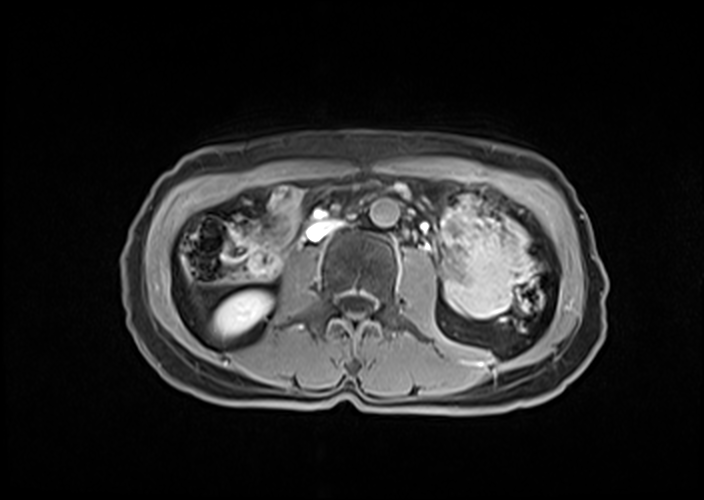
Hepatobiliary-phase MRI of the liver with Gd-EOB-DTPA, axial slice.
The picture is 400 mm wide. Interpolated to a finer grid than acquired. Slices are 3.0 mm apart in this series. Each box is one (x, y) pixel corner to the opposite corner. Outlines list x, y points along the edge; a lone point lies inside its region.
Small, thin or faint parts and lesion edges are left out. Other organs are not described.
{"right paraspinal muscle group (erector spinae)": "(238, 332) to (345, 389)", "left paraspinal muscle group (erector spinae)": "(362, 338) to (485, 397)"}